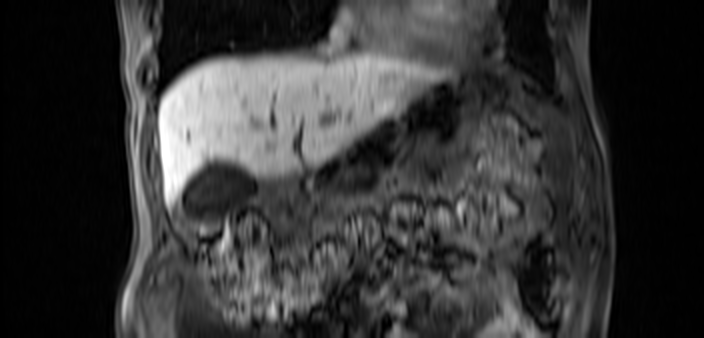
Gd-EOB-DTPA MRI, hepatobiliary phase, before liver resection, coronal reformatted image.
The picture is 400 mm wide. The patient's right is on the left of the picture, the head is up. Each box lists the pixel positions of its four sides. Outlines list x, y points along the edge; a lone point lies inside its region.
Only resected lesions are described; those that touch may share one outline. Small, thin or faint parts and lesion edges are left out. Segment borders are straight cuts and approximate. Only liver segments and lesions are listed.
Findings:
- Segment II: outline (339, 58) (402, 58) (405, 63) (420, 63) (423, 69) (450, 69) (453, 77) (441, 78) (430, 89) (417, 89) (404, 105) (377, 120) (372, 131) (306, 131) (310, 122) (328, 109) (326, 96) (338, 88) (332, 80) (342, 77)
- Segment III: left=302, top=132, right=367, bottom=163
- Segment IV: outline (217, 53) (308, 53) (337, 63) (341, 77) (331, 80) (337, 88) (325, 96) (327, 109) (293, 133) (300, 168) (255, 173) (246, 163) (225, 163) (213, 142) (192, 131) (204, 98) (200, 80) (220, 61)
- Segment V: left=160, top=132, right=223, bottom=205
- Segment VIII: outline (201, 58) (218, 58) (219, 61) (214, 68) (205, 68) (201, 75) (199, 88) (203, 98) (197, 114) (191, 117) (191, 131) (159, 131) (156, 125) (158, 101) (168, 85)
No resected lesion lies on this slice.